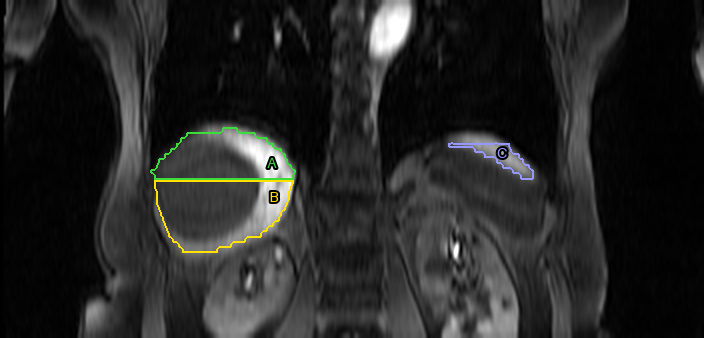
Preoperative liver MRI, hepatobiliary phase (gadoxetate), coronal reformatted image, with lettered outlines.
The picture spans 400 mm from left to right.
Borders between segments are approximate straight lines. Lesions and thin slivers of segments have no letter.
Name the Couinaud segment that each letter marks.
A: S7
B: S6
C: S3